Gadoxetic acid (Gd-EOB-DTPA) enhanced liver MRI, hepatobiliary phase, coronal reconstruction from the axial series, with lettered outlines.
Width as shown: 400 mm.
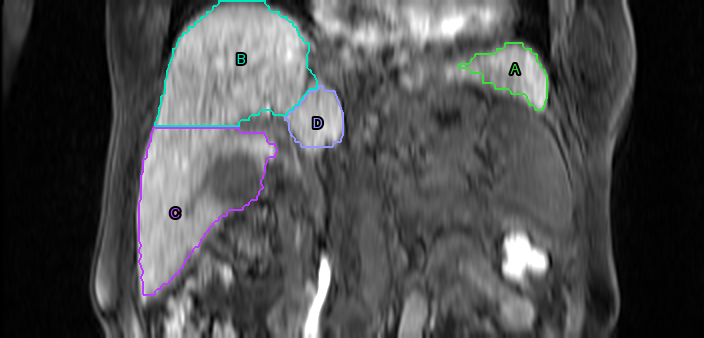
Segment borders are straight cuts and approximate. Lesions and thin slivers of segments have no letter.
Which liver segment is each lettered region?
A: segment II (left lateral section, superior)
B: segment VIII (right anterior section, superior)
C: segment V (right anterior section, inferior)
D: segment I (caudate lobe)